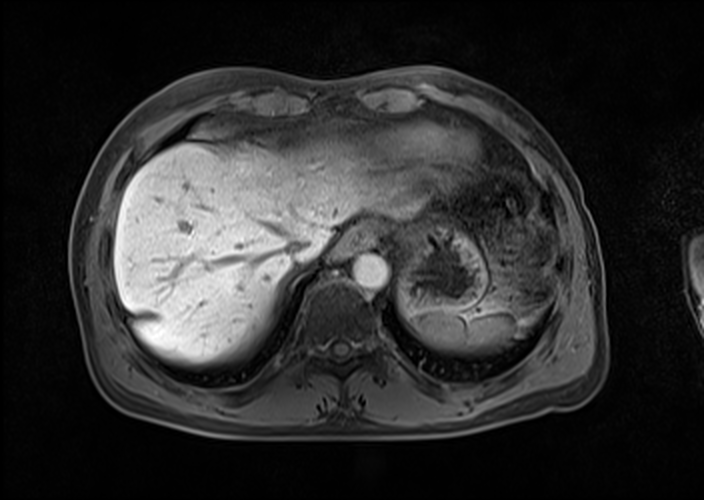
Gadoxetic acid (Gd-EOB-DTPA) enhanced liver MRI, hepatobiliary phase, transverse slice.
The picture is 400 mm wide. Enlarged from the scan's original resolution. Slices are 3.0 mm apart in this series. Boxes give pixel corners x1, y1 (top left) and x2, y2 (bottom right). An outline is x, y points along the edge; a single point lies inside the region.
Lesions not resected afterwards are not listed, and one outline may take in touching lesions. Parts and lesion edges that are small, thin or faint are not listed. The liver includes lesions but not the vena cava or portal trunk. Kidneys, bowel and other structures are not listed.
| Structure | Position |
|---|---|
| liver | x1=114 y1=142 x2=383 y2=363 |
| spleen | x1=422 y1=314 x2=505 y2=345 |
No resected lesion lies on this slice.